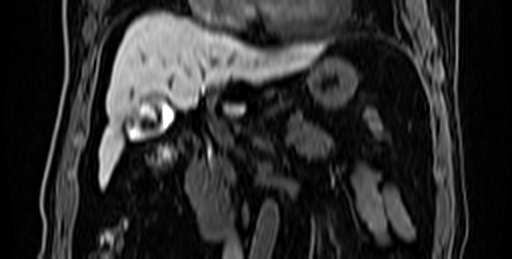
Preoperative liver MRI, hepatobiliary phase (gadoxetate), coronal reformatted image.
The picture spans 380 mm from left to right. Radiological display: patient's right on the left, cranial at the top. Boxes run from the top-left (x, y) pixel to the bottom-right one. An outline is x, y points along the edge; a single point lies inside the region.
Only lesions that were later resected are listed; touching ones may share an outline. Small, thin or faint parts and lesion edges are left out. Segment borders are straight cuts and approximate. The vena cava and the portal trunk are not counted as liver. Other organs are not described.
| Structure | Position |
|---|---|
| liver | outline 149,8 188,16 212,36 232,36 253,49 325,47 304,68 268,84 215,80 197,94 197,108 172,108 168,96 137,96 137,104 121,118 129,140 121,142 104,189 98,180 98,159 102,130 110,124 106,98 114,57 132,21 and box (226, 105) to (245, 116) |
No resected lesion lies on this slice.